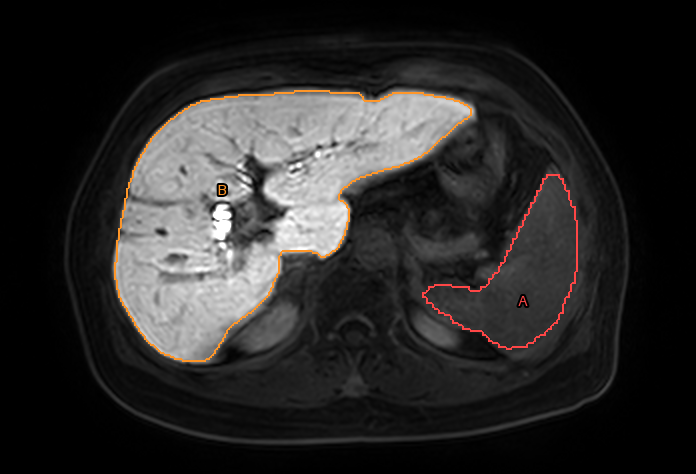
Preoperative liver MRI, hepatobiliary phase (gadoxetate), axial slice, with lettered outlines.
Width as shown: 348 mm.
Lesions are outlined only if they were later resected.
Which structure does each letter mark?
A: spleen
B: liver